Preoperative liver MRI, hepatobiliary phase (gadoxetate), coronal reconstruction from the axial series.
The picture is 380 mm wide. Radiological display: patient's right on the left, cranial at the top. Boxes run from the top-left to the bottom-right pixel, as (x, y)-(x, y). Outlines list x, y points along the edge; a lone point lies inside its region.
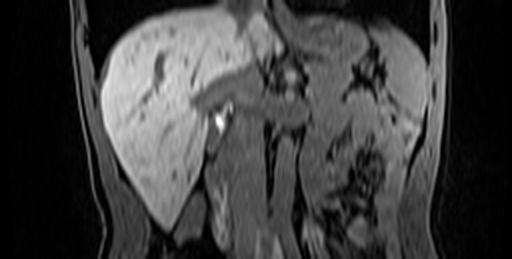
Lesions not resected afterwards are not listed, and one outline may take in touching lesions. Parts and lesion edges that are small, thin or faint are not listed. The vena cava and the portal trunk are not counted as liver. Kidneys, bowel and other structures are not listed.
The liver is seen at outline (181, 8) (220, 8) (240, 40) (258, 12) (279, 47) (272, 48) (262, 60) (242, 56) (232, 72) (189, 98) (191, 108) (202, 113) (207, 122) (201, 164) (173, 225) (163, 226) (148, 209) (114, 148) (104, 124) (102, 90) (118, 41) (149, 16). Spleen: outline (375, 24) (394, 24) (427, 61) (425, 91) (429, 95) (421, 120) (414, 120) (406, 108) (400, 108) (402, 102) (384, 83) (392, 65) (380, 55) (370, 35).
No resected lesion lies on this slice.